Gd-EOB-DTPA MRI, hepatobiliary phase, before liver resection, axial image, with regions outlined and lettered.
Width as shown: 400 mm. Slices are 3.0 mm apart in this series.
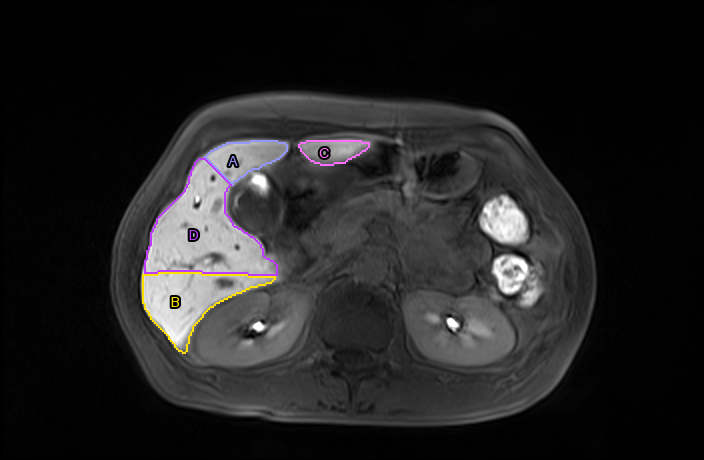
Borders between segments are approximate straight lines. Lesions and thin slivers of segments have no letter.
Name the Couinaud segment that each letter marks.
A: S4
B: S6
C: S3
D: S5